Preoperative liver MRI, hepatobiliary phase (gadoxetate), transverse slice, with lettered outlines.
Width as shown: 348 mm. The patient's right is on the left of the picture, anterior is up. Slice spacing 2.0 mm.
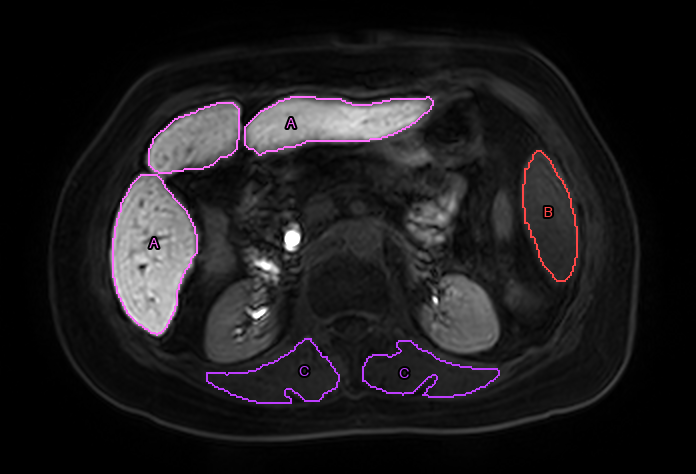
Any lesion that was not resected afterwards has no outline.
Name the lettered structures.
A: liver
B: spleen
C: paraspinal muscle group